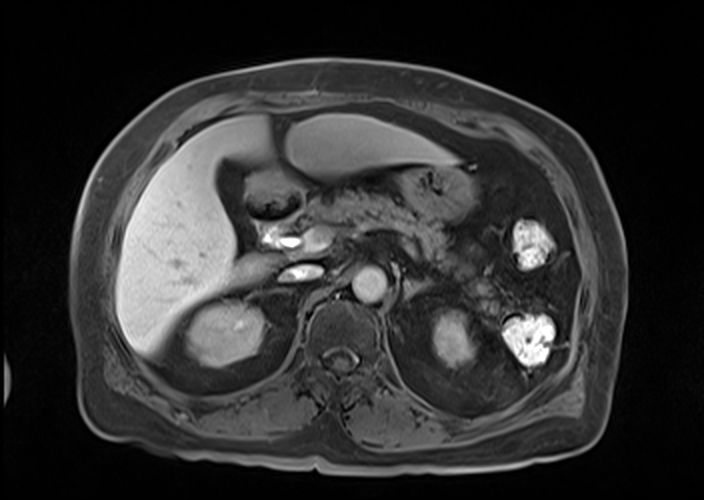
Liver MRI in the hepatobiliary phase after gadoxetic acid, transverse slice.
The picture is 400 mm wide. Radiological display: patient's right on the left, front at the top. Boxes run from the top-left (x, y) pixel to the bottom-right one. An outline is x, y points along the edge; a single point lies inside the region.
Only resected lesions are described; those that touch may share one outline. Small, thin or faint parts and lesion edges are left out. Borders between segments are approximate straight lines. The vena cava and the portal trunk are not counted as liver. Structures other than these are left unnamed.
Liver: outline 242,116 269,118 273,142 271,155 267,161 255,155 224,157 215,168 215,191 237,238 235,261 255,252 271,264 269,275 236,281 223,291 200,299 179,316 157,353 142,355 126,341 116,317 116,274 126,226 150,180 174,152 200,132 and outline 320,114 359,114 387,122 441,146 457,156 457,163 398,163 372,165 343,173 308,173 288,159 286,138 296,124. Right paraspinal musculature: outline 286,382 297,384 294,400 311,400 310,390 318,382 327,392 323,403 315,404 317,413 310,415 299,429 228,433 210,429 200,421 212,410 239,412 238,404 247,404. The left paraspinal musculature occupies outline 354,388 363,390 357,405 368,410 374,407 370,396 376,390 391,392 414,418 437,422 443,437 427,445 354,441 346,424 348,412 356,404 352,401 344,407 344,398.